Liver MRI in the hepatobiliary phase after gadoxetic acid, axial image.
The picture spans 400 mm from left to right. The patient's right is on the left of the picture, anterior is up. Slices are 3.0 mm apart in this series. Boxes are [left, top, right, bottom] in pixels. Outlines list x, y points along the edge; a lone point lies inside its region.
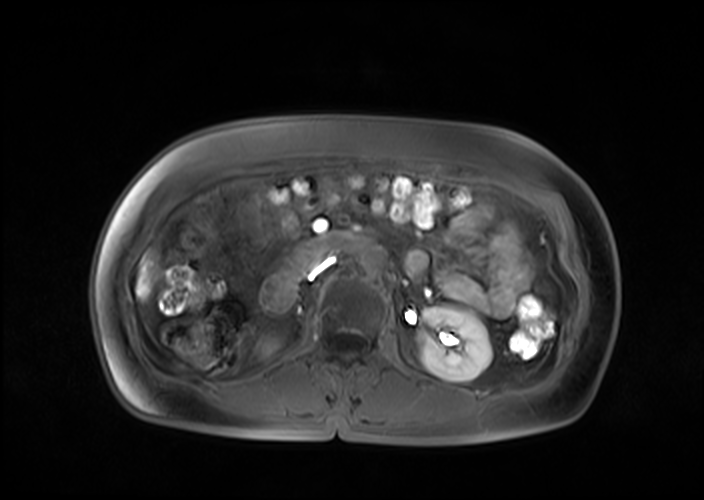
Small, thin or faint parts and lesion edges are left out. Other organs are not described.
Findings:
- Right paraspinal muscle group (erector spinae): (297, 389)
- Left paraspinal muscle group (erector spinae): (388, 397)